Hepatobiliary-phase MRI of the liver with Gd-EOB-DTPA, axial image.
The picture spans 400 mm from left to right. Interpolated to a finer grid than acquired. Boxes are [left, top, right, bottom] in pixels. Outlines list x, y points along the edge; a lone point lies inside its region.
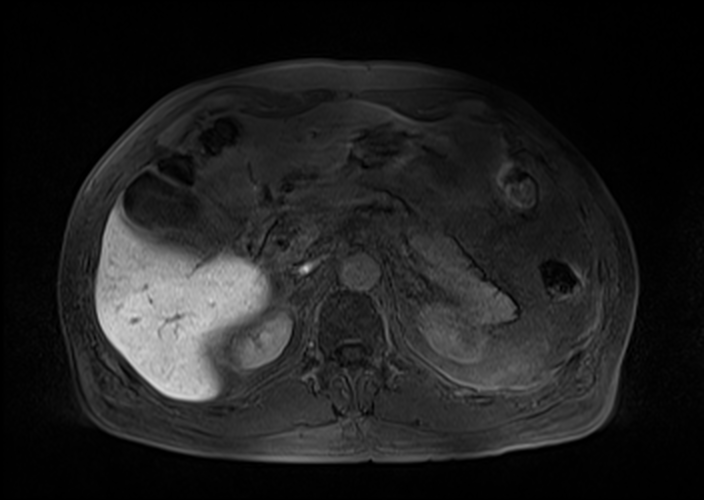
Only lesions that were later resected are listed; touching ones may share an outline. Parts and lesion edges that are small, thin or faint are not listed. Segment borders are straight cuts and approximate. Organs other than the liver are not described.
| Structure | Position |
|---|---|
| S5 | outline 116,204 121,204 119,217 123,225 138,238 176,252 193,254 196,258 239,258 255,266 267,285 104,327 98,311 98,274 106,226 |
| S6 | outline 266,286 267,301 261,313 230,327 223,339 215,344 211,367 216,376 221,376 223,389 205,399 182,399 160,391 128,361 104,329 |